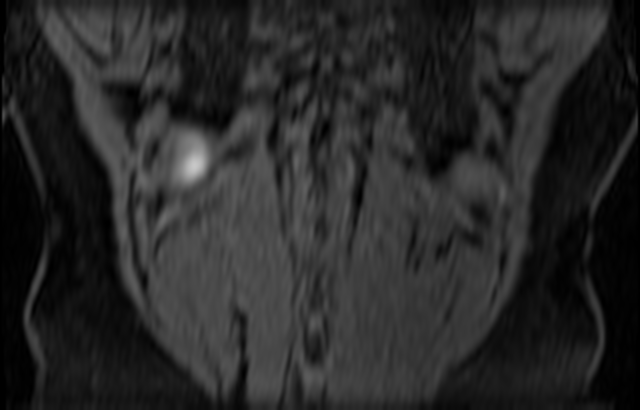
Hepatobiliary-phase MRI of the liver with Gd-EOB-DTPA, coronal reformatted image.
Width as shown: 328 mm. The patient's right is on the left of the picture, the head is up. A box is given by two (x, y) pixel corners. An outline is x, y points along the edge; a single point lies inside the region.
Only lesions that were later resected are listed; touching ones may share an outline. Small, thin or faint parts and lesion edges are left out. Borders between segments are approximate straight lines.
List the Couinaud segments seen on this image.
Segment VI.
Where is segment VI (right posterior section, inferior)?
(190, 167).